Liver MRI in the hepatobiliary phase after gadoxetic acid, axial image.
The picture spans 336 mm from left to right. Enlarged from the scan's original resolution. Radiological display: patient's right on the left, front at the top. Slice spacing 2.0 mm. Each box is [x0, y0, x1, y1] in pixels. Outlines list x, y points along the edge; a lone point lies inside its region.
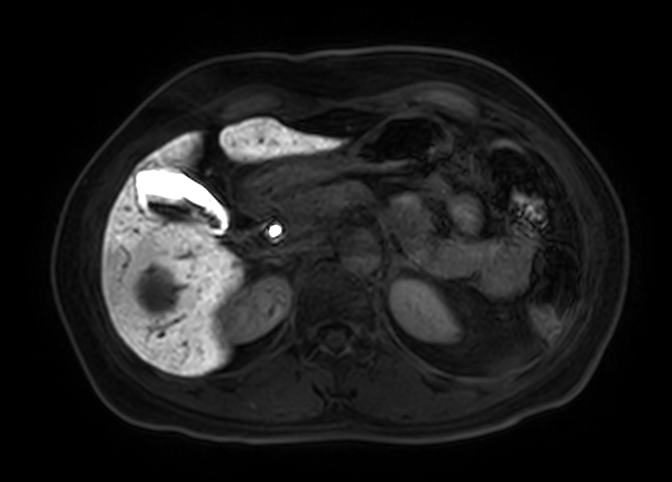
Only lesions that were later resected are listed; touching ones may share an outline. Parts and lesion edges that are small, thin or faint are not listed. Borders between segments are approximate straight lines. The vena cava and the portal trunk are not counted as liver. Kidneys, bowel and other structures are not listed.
The liver lies at [104, 132, 235, 375] and [220, 118, 337, 159]. The lesion lies at [134, 266, 177, 315], located in segment 6, partly also segment 5, 26 mm across on this slice, darker than the surrounding parenchyma.